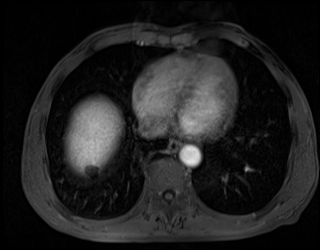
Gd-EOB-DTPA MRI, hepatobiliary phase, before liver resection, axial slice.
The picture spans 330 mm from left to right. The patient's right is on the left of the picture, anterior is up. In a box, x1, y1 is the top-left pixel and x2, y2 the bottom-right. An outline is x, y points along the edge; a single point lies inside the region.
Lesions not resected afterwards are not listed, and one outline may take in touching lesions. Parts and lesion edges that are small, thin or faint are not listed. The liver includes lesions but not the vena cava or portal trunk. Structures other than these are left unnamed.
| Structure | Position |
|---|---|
| liver | outline 96,97 106,99 118,112 121,123 121,135 109,159 99,169 94,177 90,177 84,172 80,171 73,163 69,155 67,134 76,108 85,101 |
| lesion | outline 90,164 97,166 99,169 98,173 94,177 90,177 85,173 85,166; 16 mm across on this slice; darker than the surrounding parenchyma |